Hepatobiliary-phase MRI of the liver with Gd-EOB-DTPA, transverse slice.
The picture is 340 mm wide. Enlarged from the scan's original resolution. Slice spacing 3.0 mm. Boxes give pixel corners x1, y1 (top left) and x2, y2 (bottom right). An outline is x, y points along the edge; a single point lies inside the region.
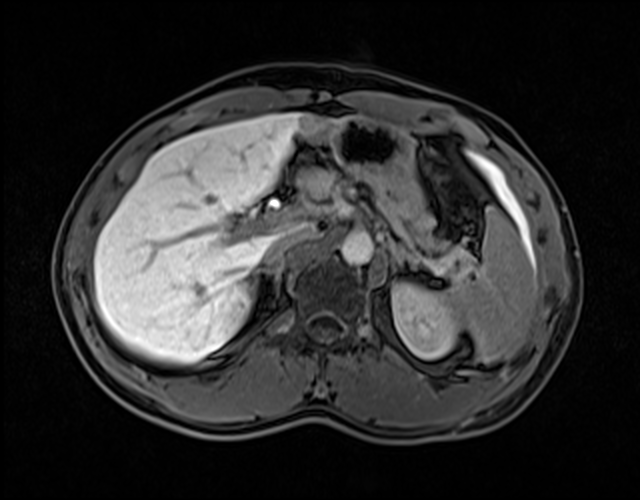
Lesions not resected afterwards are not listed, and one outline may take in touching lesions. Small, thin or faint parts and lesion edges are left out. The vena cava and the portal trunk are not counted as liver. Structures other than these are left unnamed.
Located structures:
- Liver: outline 268,114 317,114 335,126 335,133 329,141 312,143 296,127 275,181 253,201 230,211 221,222 221,233 236,244 269,238 261,257 243,276 247,290 245,317 219,347 193,361 156,357 124,341 108,323 98,301 96,250 104,226 156,152 186,136 and outline 468,152 483,156 501,174 505,185 509,188 513,199 525,216 531,251 528,251 524,243 518,222 512,215 510,208 502,201 488,176 478,167
- Spleen: outline 490,208 495,208 511,226 521,251 525,252 531,270 533,305 527,323 513,341 497,357 480,359 466,318 450,294 477,282 484,273 486,212
- Right paraspinal musculature: x1=160 y1=350 x2=313 y2=417
- Left paraspinal musculature: x1=332 y1=356 x2=499 y2=425
- Hepatic lesion 1: x1=220 y1=298 x2=247 y2=333; 21 mm across on this slice
- Hepatic lesion 2: x1=298 y1=114 x2=335 y2=143; measuring 21 mm on this slice; darker than the surrounding parenchyma